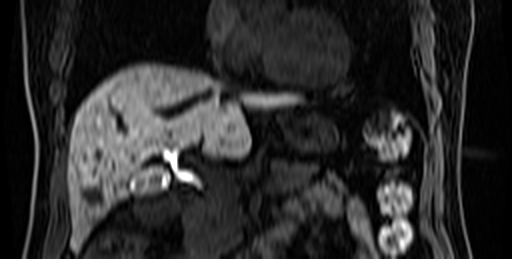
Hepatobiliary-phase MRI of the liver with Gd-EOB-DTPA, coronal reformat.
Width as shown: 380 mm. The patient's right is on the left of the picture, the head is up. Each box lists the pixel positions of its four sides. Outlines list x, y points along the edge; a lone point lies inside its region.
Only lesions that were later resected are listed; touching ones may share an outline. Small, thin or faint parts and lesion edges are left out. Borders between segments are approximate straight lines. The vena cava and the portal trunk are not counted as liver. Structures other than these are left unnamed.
Liver: outline (144, 61) (204, 73) (215, 82) (222, 105) (241, 93) (294, 93) (297, 99) (295, 104) (275, 104) (273, 108) (241, 106) (251, 138) (244, 157) (211, 157) (204, 152) (201, 137) (188, 145) (164, 145) (150, 153) (129, 175) (125, 197) (113, 201) (103, 217) (95, 219) (79, 249) (73, 250) (68, 159) (76, 114) (103, 81). The liver lesion occupies left=80, top=186, right=103, bottom=213, lying in segment 5, longest diameter 23 mm here, hypointense relative to the liver.